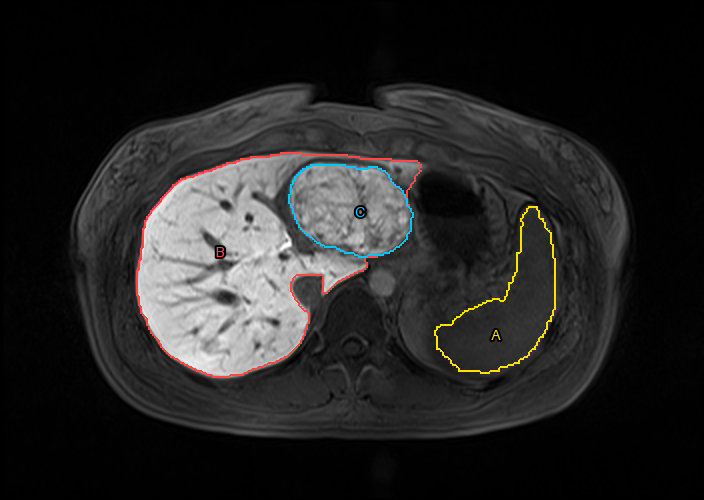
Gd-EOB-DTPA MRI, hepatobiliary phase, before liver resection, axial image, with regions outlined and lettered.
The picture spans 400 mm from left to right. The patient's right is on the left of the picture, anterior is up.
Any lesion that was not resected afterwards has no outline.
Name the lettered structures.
A: spleen
B: liver
C: lesion (later resected)